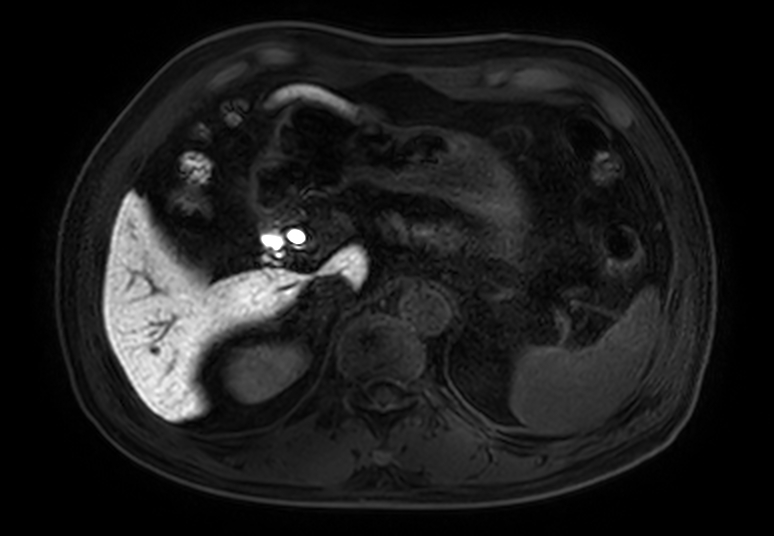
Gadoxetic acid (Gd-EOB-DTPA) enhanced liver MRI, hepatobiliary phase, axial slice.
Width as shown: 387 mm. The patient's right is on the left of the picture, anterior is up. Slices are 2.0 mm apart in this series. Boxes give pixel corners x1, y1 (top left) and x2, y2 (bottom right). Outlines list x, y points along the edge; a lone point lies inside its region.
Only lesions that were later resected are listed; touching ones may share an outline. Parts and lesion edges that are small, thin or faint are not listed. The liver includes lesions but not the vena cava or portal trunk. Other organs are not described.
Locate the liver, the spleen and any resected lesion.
Liver: outline 136,190 151,235 180,266 198,278 219,284 262,268 281,268 303,278 301,289 293,297 280,299 267,313 232,323 209,340 199,354 193,374 199,413 181,421 164,419 140,401 112,353 104,319 110,246 122,206 and outline 346,250 359,250 367,264 367,273 361,283 348,283 330,271 332,260. The spleen occupies outline 646,286 659,292 659,313 651,351 629,393 605,417 581,429 542,431 522,423 512,411 508,390 524,348 577,352 595,346.
No resected lesion lies on this slice.